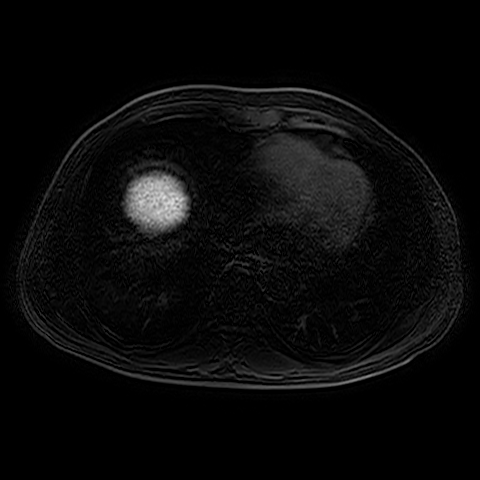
Preoperative liver MRI, hepatobiliary phase (gadoxetate), transverse slice.
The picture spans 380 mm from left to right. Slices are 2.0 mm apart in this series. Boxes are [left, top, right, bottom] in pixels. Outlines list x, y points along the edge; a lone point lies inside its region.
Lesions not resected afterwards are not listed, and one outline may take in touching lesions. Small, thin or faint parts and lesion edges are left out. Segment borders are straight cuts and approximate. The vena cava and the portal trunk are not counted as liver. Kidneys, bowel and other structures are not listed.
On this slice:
- Liver: [126, 174, 186, 229]
No resected lesion lies on this slice.